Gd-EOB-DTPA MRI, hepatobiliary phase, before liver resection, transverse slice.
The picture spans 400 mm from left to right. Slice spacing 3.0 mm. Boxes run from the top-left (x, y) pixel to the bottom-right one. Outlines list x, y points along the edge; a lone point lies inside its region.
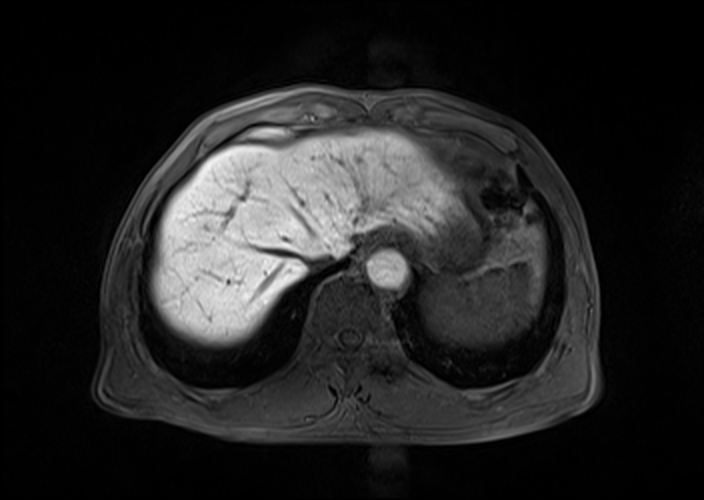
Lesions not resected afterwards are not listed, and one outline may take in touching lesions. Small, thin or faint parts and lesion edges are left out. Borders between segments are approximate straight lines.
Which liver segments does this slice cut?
Couinaud segments I, II, IV, VII and VIII.
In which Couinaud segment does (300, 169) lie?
Couinaud segment IV.
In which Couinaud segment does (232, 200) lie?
Couinaud segment VIII.
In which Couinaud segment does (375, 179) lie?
Couinaud segment II.